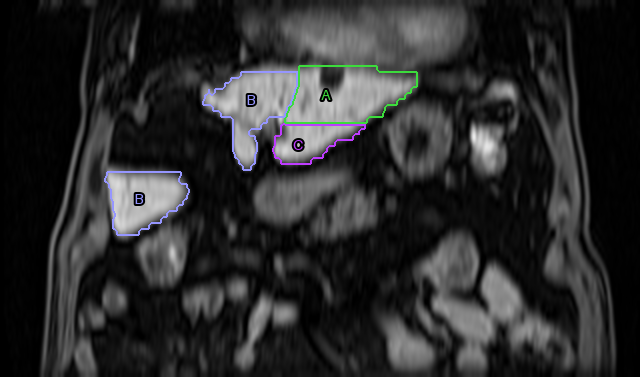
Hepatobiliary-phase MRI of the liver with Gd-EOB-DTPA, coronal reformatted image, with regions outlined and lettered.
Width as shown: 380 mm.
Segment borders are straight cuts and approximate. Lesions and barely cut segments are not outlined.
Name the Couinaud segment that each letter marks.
A: segment II
B: segment IV
C: segment III